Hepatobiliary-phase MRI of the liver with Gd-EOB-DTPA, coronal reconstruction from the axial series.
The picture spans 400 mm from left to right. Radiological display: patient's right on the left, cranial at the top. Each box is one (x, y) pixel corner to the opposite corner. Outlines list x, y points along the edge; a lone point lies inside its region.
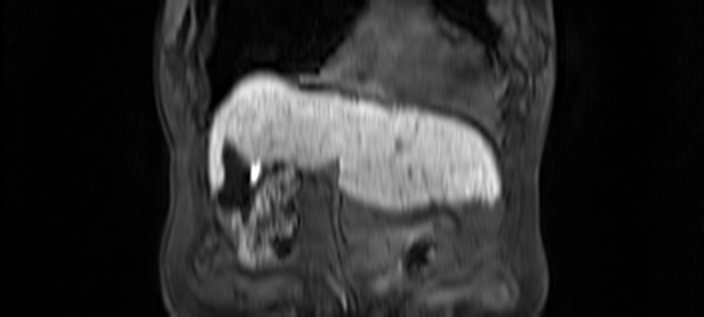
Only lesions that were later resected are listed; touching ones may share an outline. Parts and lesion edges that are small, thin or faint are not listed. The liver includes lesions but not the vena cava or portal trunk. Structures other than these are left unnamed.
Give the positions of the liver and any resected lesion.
The liver is seen at outline 247,74 276,74 297,90 338,90 350,100 374,100 389,111 412,106 460,116 493,154 501,181 497,199 387,210 342,194 336,163 305,173 276,157 242,157 226,142 221,149 225,172 215,189 210,167 214,117 224,96.